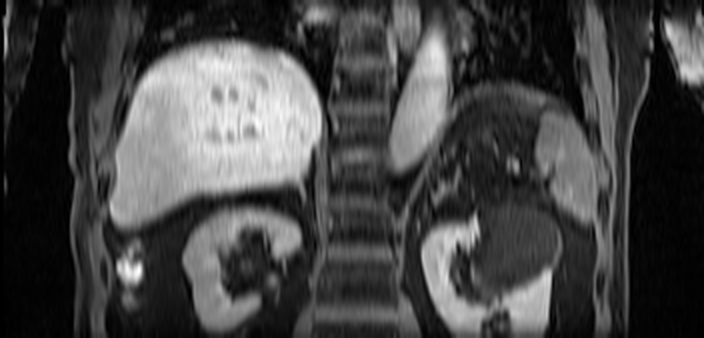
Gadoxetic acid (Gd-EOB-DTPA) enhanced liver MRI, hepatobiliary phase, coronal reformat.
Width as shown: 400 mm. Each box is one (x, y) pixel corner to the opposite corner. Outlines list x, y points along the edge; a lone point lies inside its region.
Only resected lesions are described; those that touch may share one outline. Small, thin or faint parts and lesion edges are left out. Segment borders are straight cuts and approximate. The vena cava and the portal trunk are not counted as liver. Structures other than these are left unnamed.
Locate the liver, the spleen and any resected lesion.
The liver occupies (110, 42) to (321, 231). Spleen: (540, 111) to (597, 221).